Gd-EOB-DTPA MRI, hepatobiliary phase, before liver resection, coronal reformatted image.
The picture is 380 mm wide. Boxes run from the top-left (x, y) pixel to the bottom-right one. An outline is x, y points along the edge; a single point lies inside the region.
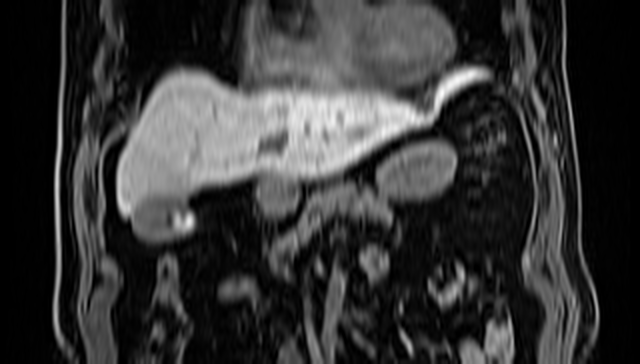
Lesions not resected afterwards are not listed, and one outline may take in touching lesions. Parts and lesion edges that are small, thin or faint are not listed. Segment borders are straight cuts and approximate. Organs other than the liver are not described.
Segment II lies at (314, 117). Segment III lies at (297, 162). Segment IV lies at (232, 137). Segment V lies at (136, 189). Segment VIII is seen at (159, 136).